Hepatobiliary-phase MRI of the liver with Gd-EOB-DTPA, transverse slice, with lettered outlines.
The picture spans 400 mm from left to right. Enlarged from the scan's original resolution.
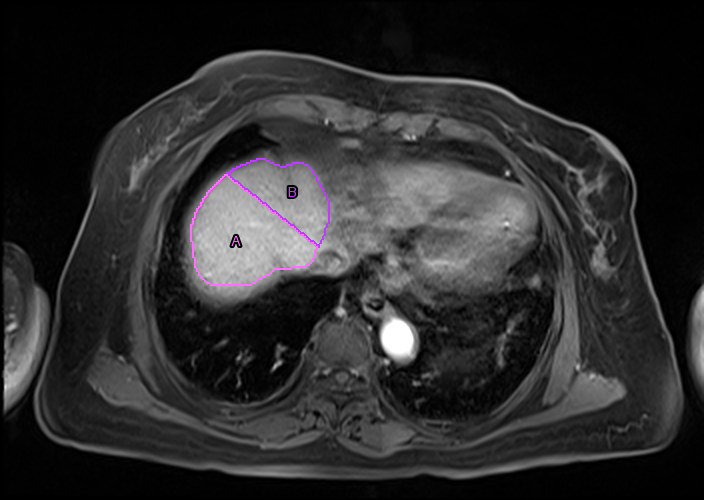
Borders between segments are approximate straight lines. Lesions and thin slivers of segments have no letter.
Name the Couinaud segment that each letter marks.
A: segment VIII
B: segment IV